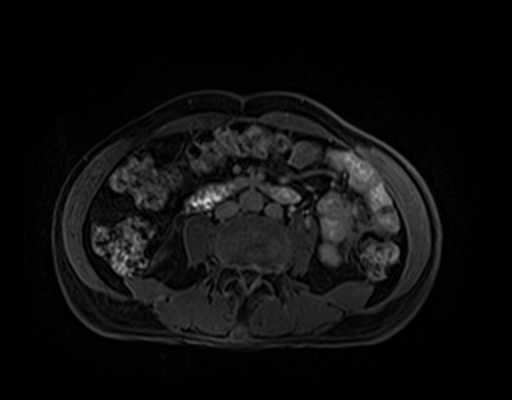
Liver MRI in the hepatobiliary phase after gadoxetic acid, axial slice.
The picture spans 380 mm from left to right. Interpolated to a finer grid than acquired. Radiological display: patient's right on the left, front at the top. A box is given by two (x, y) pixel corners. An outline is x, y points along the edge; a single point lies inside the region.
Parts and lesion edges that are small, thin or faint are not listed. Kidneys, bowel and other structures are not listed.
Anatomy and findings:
- Right paraspinal musculature: (156, 288)-(237, 333)
- Left paraspinal musculature: (250, 288)-(341, 335)